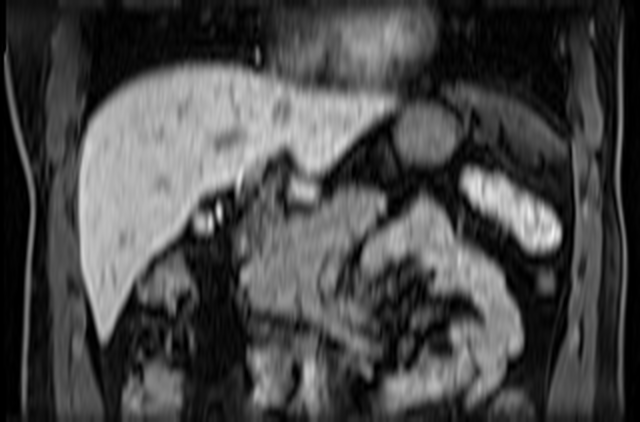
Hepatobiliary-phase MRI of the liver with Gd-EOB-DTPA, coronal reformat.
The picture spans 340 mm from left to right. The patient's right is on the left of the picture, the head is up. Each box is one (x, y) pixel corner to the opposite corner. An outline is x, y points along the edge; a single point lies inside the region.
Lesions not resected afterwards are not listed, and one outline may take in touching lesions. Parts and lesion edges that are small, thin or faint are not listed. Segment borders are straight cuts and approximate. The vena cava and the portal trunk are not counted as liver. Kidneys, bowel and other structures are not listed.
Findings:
- Liver: outline 167,66 234,66 237,73 295,92 384,92 393,103 363,126 328,170 308,171 312,197 294,196 298,173 288,151 251,164 232,184 203,190 177,235 137,271 109,334 99,335 80,255 84,140 107,99 133,79 164,73